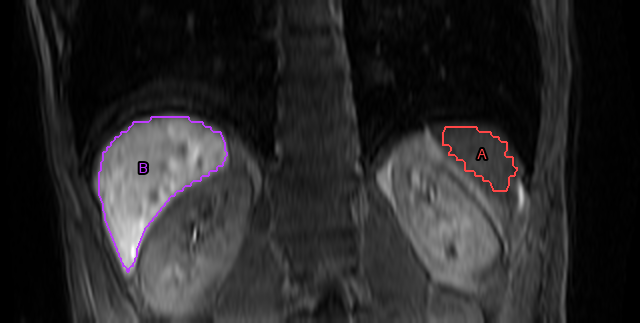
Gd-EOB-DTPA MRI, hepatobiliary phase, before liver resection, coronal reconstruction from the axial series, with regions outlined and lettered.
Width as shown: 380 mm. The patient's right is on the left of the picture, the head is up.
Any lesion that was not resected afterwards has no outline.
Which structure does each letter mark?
A: spleen
B: liver